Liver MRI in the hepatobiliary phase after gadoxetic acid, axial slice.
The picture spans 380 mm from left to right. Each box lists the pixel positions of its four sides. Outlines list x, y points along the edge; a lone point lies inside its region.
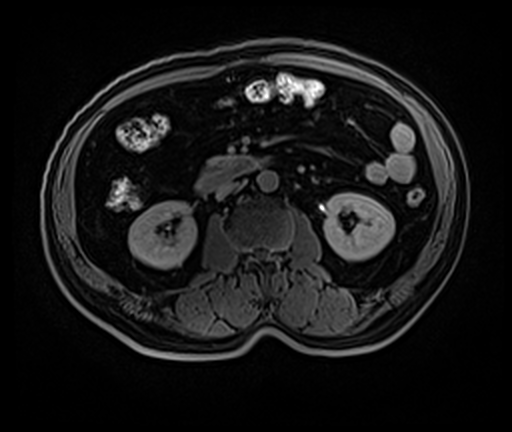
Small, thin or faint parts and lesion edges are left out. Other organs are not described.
Located structures:
- Right paraspinal musculature: left=176, top=274, right=261, bottom=335
- Left paraspinal musculature: left=272, top=272, right=357, bottom=335